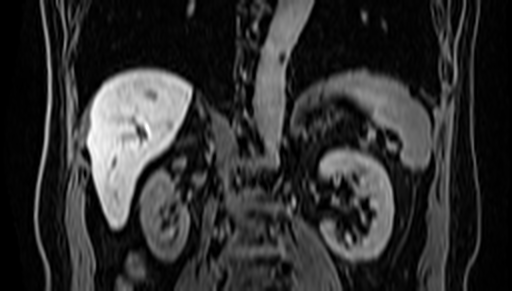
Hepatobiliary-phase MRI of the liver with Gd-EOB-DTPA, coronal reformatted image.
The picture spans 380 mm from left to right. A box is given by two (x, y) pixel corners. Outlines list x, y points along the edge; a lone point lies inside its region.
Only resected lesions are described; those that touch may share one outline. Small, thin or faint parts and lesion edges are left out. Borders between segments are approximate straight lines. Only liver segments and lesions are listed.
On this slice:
- Segment VI: outline (92, 109) (185, 109) (183, 120) (177, 126) (169, 144) (141, 166) (123, 225) (110, 225) (98, 196) (88, 148)
- Segment VII: outline (130, 69) (161, 69) (163, 73) (173, 73) (175, 77) (181, 77) (191, 86) (187, 107) (92, 108) (94, 98) (104, 82) (110, 77) (116, 77) (118, 73) (128, 73)
No resected lesion lies on this slice.